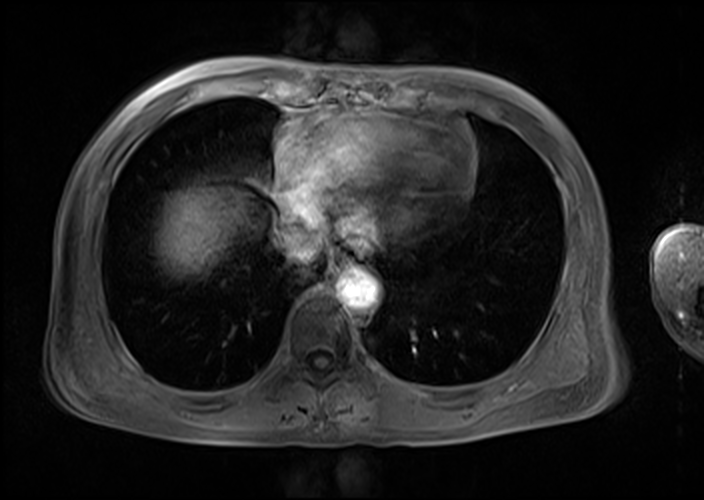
Gadoxetic acid (Gd-EOB-DTPA) enhanced liver MRI, hepatobiliary phase, axial image.
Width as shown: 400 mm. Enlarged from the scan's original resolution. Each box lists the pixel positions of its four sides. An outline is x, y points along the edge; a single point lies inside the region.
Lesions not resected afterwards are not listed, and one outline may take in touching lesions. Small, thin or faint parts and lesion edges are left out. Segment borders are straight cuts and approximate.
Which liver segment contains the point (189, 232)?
Segment VII.
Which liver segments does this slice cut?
Segments VII and VIII.
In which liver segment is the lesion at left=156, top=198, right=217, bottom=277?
Segment VII.